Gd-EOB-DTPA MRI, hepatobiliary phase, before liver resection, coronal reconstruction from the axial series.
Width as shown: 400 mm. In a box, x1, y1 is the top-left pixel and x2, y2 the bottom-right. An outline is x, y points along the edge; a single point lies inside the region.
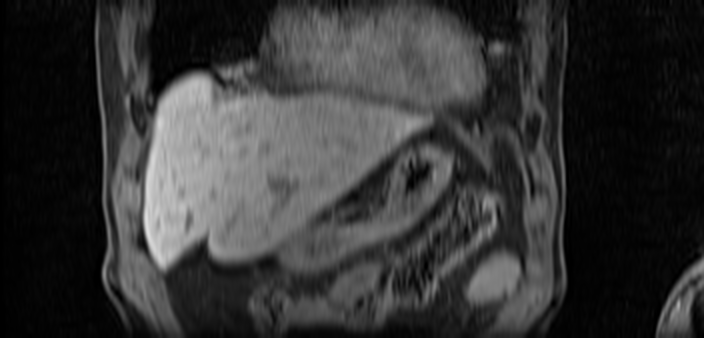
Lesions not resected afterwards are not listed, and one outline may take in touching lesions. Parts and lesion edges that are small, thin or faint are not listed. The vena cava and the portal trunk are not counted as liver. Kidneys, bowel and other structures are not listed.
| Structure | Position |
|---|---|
| liver | x1=142 y1=74 x2=427 y2=268 |
This slice passes through no resected lesion.